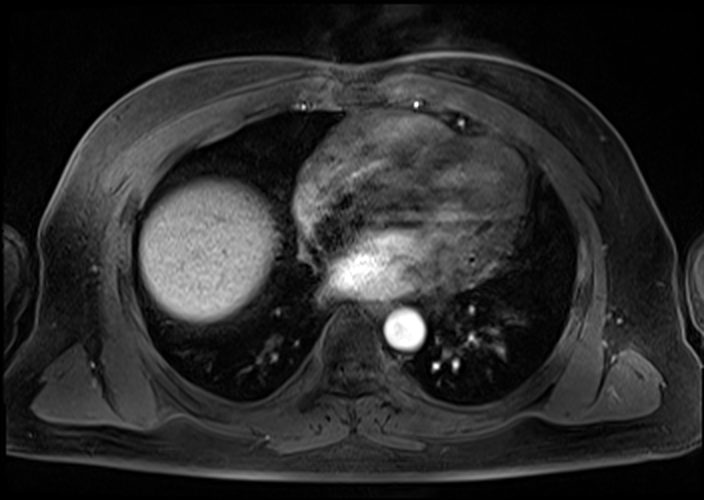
Gadoxetic acid (Gd-EOB-DTPA) enhanced liver MRI, hepatobiliary phase, axial image.
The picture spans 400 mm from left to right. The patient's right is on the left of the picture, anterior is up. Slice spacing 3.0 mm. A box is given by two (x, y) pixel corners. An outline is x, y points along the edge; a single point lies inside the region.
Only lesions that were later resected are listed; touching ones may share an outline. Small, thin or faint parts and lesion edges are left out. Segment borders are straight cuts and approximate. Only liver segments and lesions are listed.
{"segment VII (right posterior section, superior)": "outline (236, 286) (249, 287) (241, 299) (217, 313) (188, 313) (162, 301) (162, 298)", "segment VIII (right anterior section, superior)": "outline (202, 186) (239, 192) (257, 210) (263, 224) (263, 257) (259, 269) (247, 285) (164, 297) (154, 289) (146, 273) (146, 230) (166, 202)"}